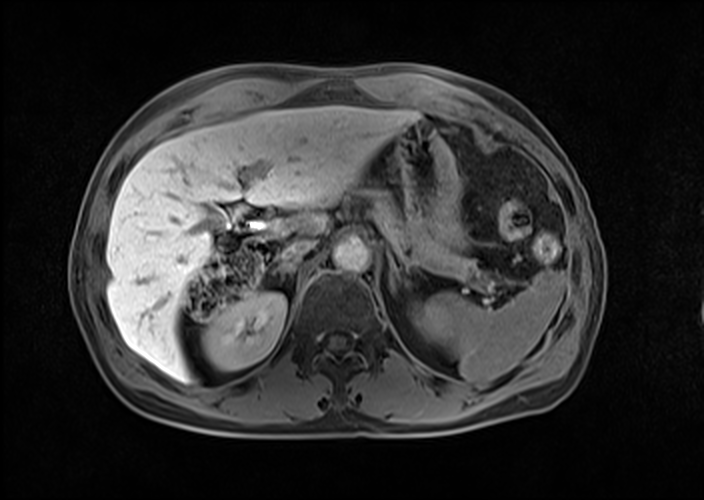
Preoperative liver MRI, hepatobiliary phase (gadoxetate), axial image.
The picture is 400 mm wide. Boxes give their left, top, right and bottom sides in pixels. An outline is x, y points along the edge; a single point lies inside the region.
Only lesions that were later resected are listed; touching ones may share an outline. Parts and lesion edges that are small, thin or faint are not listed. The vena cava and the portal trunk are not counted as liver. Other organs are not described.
The liver is seen at outline (324, 106) (419, 110) (419, 119) (367, 160) (335, 207) (252, 205) (244, 199) (245, 183) (241, 199) (195, 202) (197, 215) (213, 236) (211, 257) (185, 284) (179, 306) (179, 345) (195, 385) (170, 379) (124, 343) (106, 303) (108, 228) (128, 172) (154, 146) (198, 128) (256, 112) and point (307, 223). The spleen occupies outline (544, 274) (559, 276) (561, 295) (535, 345) (499, 377) (466, 379) (460, 373) (458, 338) (444, 333) (426, 317) (426, 304) (440, 292) (449, 292) (476, 310) (497, 314). The right paraspinal musculature occupies left=218, top=366, right=329, bottom=419. The left paraspinal musculature occupies outline (386, 360) (405, 372) (416, 386) (429, 390) (436, 398) (461, 394) (463, 403) (447, 415) (425, 419) (364, 415) (360, 411) (360, 398) (356, 395) (348, 399) (348, 386) (358, 376) (365, 376) (368, 380) (379, 378).